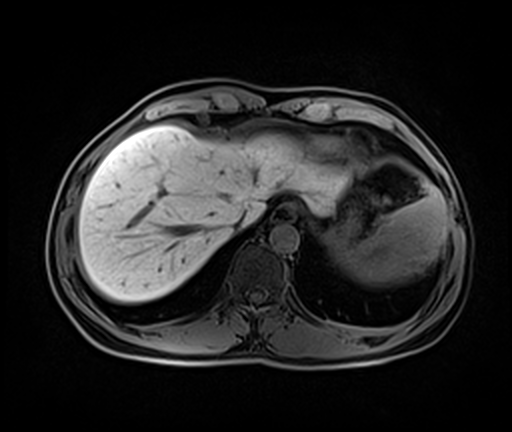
Liver MRI in the hepatobiliary phase after gadoxetic acid, transverse slice.
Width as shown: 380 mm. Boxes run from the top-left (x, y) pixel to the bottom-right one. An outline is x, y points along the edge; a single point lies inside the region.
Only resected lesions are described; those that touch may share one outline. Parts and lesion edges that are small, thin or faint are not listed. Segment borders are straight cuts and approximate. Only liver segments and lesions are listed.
Couinaud segment I: outline 254,198 263,198 264,200 267,200 267,203 263,208 263,213 255,221 252,221 249,225 244,227 242,225 242,216 240,215 242,206 248,200 253,200. Couinaud segment II occupies outline 268,130 291,132 306,156 320,164 347,168 349,185 337,196 333,215 316,215 302,194 289,187 272,191 269,199 248,199 240,211 230,144 245,144. Couinaud segment IV: outline 170,126 179,126 204,140 223,140 229,144 239,211 132,137 140,132. Couinaud segment VII lies at outline 226,230 229,230 231,239 224,241 197,271 169,293 143,303 122,303 104,295 84,271 78,251 78,240 86,238. Couinaud segment VIII is seen at outline 124,138 133,138 239,212 233,227 225,231 158,231 80,239 80,206 90,176 100,165 102,158.
This slice passes through no resected lesion.